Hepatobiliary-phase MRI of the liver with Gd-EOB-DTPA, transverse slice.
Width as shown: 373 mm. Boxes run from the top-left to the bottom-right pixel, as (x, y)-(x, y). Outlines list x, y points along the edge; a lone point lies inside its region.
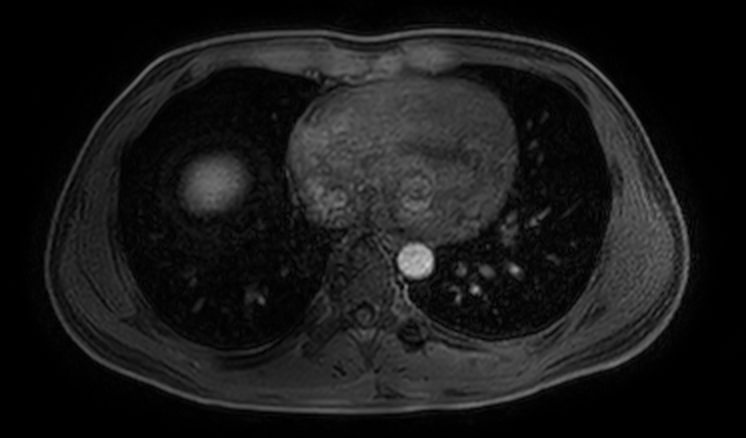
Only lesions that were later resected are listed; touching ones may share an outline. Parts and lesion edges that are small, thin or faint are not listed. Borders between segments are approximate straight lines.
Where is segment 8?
Outline (204, 154) (231, 156) (249, 174) (245, 199) (217, 215) (194, 215) (180, 189) (184, 168).
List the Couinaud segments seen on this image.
Segment 8.
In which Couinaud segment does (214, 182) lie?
Segment 8.